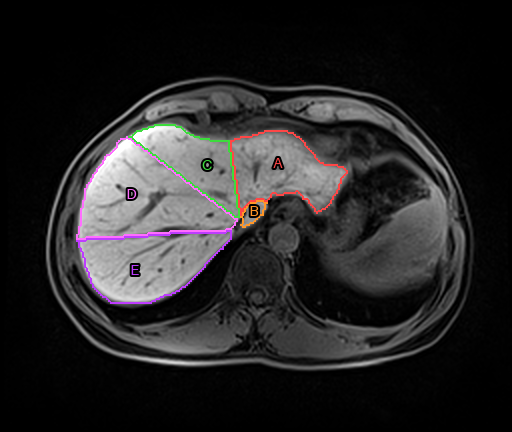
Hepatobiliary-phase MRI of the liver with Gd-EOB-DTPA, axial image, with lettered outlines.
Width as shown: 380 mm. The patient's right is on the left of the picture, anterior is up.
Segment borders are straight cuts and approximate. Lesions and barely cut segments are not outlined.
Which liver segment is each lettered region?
A: segment 2
B: segment 1
C: segment 4
D: segment 8
E: segment 7